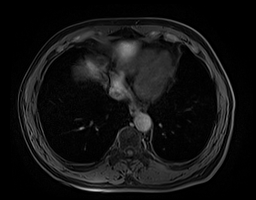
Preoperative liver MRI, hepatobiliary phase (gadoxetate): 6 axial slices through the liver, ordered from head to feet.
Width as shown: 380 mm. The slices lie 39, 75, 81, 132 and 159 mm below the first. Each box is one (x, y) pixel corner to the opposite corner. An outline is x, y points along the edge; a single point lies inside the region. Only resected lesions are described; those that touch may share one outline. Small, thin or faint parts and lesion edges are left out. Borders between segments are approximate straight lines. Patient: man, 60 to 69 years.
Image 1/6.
Cuts segments II and IV.
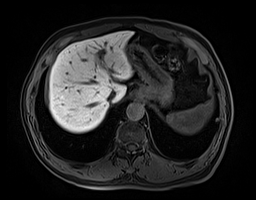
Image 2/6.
Cuts segments I, II, IV, VII and VIII.
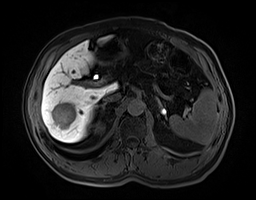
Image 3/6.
Cuts segments I, IV, V and VI. Hepatic lesion at (52, 103) to (76, 129), lying in segment VI, 42 mm across on this slice, hypointense relative to the liver.
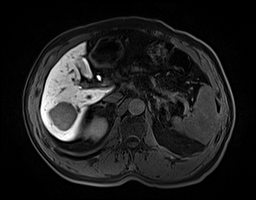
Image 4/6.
Cuts segments IV, V and VI. Hepatic lesion at (49, 102) to (76, 131), in segment VI, 46 mm across on this slice, darker than the surrounding parenchyma.
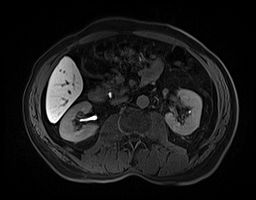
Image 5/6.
Cuts segments V and VI.
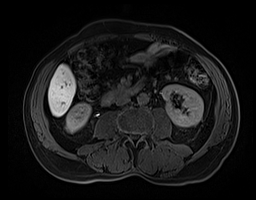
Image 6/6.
Cuts the liver.
Summary: hepatic lesion in segment VI, up to 46 mm across; later resected. Histology of the resected specimen: hepatocellular carcinoma. Non-tumoral liver on pathology: hepatitis.